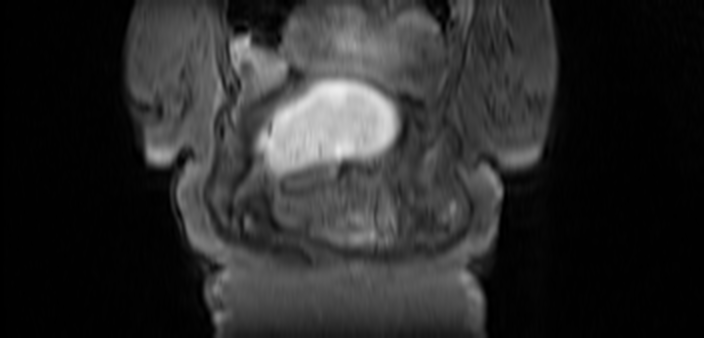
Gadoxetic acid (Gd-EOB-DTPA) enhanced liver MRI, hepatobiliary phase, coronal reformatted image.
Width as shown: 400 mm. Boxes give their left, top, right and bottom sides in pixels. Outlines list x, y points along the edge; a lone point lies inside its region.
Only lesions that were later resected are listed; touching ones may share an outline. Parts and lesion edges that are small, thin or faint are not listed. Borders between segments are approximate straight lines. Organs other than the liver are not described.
Segment II lies at outline (323, 79) (358, 79) (361, 85) (377, 85) (377, 88) (383, 95) (387, 96) (391, 104) (288, 105) (289, 100) (294, 100) (296, 95) (304, 95) (307, 90) (312, 88) (313, 84) (320, 85). Segment III is seen at outline (391, 105) (397, 107) (399, 130) (386, 152) (343, 152) (334, 163) (317, 163) (300, 173) (271, 173) (262, 157) (266, 138) (278, 125) (276, 117) (284, 116) (288, 106). Segment IV is seen at outline (287, 95) (295, 95) (295, 98) (287, 101) (284, 115) (275, 117) (277, 125) (271, 135) (265, 138) (261, 152) (258, 147) (252, 146) (254, 138) (262, 135) (261, 127) (270, 125) (268, 117) (278, 109) (278, 101) (284, 100).
No resected lesion lies on this slice.